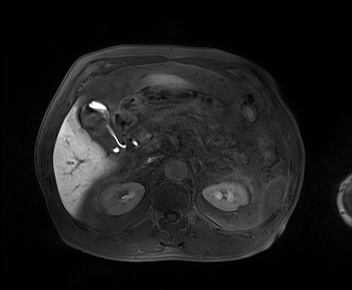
Hepatobiliary-phase MRI of the liver with Gd-EOB-DTPA, axial slice.
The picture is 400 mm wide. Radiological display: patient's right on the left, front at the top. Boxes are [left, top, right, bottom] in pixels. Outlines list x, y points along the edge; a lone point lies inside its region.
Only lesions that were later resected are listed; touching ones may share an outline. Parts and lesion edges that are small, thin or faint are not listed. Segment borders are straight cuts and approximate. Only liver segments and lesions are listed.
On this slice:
- S3: outline 154,74 165,74 166,75 177,76 188,81 191,84 191,85 190,86 169,87 168,86 165,86 163,84 160,83 147,83 145,81 145,78 149,75 153,75
- S5: outline 74,105 76,105 76,115 80,126 105,150 108,155 118,160 119,165 116,168 54,168 54,151 57,138 65,118
- S6: outline 91,168 110,168 114,169 109,174 103,177 95,178 91,182 81,196 76,213 72,215 63,203 58,190 54,171
No resected lesion lies on this slice.